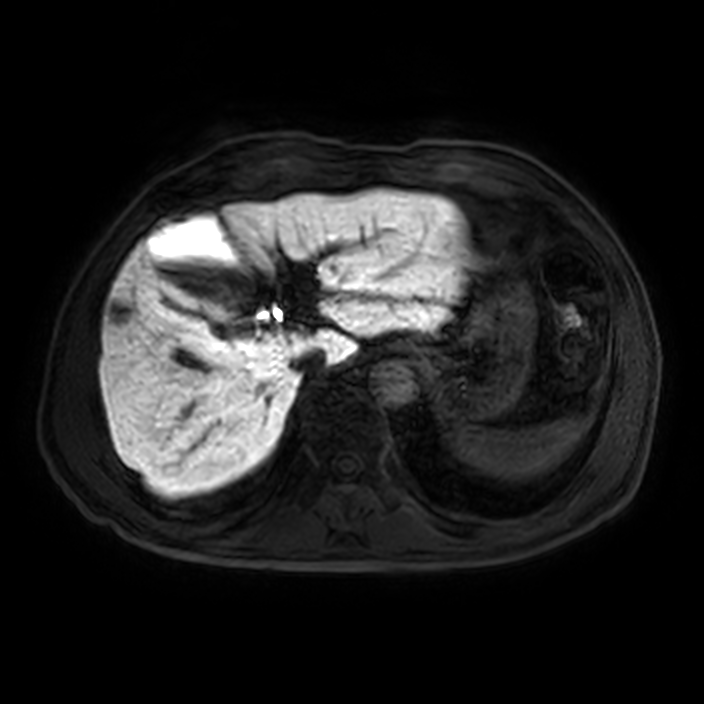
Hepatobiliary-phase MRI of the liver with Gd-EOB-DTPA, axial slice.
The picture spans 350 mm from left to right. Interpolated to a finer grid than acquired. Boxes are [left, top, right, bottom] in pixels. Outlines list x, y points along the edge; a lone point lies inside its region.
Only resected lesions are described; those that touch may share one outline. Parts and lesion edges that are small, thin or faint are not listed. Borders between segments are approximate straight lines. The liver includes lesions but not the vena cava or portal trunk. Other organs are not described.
{"liver": "outline 372,190 455,210 467,257 443,317 354,335 357,349 333,365 317,349 296,353 293,401 257,463 209,489 154,489 116,449 100,377 102,318 136,248 147,246 164,286 288,340 341,330 324,311 318,262 276,245 271,265 258,265 224,210", "spleen": "outline 554,422 577,424 577,435 559,455 550,457 541,467 526,469 525,473 500,473 499,469 472,461 460,449 462,428 531,430", "lesion": "outline 116,296 125,298 125,301 131,308 129,319 127,323 123,325 114,325 110,323 108,319 110,302 112,298; in segment VIII; measuring 15 mm on this slice; hypointense to the surrounding liver"}